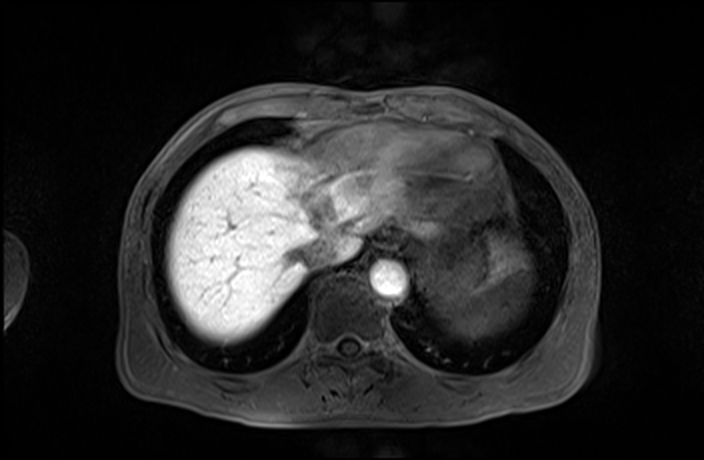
Gd-EOB-DTPA MRI, hepatobiliary phase, before liver resection, axial slice.
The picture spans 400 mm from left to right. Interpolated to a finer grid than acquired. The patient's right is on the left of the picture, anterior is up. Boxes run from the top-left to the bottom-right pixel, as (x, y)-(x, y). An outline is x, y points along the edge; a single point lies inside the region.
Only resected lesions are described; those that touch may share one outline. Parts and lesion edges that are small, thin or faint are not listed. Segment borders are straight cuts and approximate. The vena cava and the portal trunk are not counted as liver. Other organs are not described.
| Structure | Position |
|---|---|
| liver | (168, 148)-(381, 341) |
| spleen | (458, 308)-(505, 331) |